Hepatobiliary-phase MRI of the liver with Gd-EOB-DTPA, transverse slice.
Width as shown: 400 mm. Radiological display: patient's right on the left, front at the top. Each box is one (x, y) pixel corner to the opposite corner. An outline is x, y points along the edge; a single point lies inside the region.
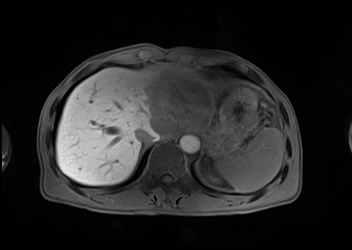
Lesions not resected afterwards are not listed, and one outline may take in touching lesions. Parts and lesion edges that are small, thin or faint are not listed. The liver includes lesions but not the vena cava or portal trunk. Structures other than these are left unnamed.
Liver: (56, 65) to (213, 185). The spleen occupies (215, 128) to (281, 190). The focal liver lesion lies at (144, 69) to (213, 137), 85 mm across on this slice, hypointense relative to the liver.